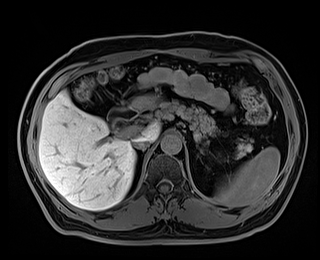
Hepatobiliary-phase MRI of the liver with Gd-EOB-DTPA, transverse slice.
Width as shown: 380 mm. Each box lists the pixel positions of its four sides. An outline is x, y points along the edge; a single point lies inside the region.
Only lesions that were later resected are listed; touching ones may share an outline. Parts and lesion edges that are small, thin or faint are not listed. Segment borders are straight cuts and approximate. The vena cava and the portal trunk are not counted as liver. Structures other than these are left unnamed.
Anatomy and findings:
- Liver: left=39, top=92, right=135, bottom=210 and left=137, top=122, right=160, bottom=141
- Spleen: outline (269, 148) (273, 148) (277, 152) (278, 164) (277, 172) (268, 187) (255, 198) (243, 203) (226, 203) (218, 201) (216, 197) (225, 190) (225, 188) (241, 171) (242, 168) (252, 161) (258, 154)
No lesion that was later resected is cut by this slice.